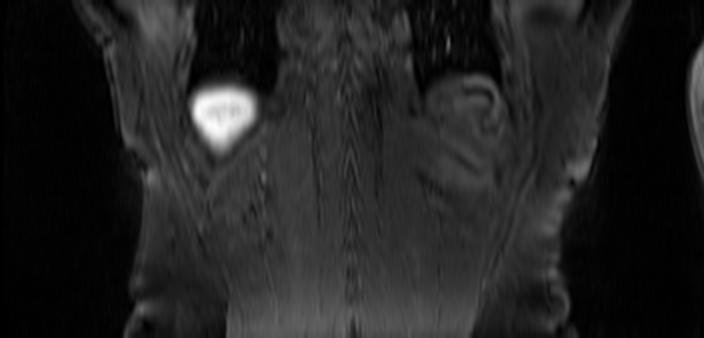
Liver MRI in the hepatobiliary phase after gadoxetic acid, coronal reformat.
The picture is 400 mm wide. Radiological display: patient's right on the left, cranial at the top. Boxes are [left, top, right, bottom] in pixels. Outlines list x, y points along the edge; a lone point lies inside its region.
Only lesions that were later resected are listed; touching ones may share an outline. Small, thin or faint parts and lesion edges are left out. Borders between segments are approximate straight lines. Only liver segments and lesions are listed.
Segment VI occupies outline 202,127 241,127 241,130 234,136 229,136 226,142 213,142. Segment VII: outline 205,90 242,90 251,101 251,114 247,125 199,126 194,107 198,96.